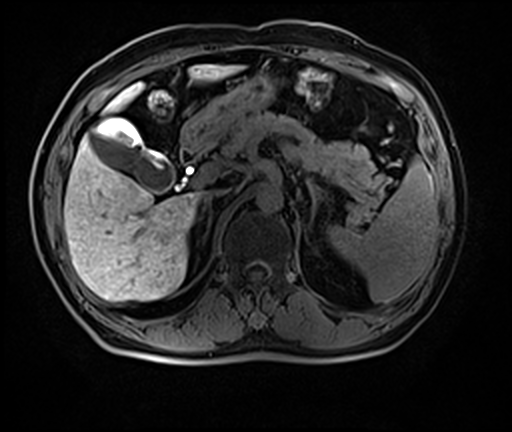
Gadoxetic acid (Gd-EOB-DTPA) enhanced liver MRI, hepatobiliary phase, axial image.
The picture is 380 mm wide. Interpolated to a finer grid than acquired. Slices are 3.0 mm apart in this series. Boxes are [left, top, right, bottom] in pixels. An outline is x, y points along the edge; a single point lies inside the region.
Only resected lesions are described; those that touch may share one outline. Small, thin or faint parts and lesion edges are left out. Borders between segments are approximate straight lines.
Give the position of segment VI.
Outline 192,216 185,234 187,261 183,279 173,291 157,299 106,299 84,283 72,263 68,243 70,236 151,226.
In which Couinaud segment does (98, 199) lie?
Segment V.
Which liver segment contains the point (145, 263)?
Segment VI.
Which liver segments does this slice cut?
Segments III, IV, V and VI.